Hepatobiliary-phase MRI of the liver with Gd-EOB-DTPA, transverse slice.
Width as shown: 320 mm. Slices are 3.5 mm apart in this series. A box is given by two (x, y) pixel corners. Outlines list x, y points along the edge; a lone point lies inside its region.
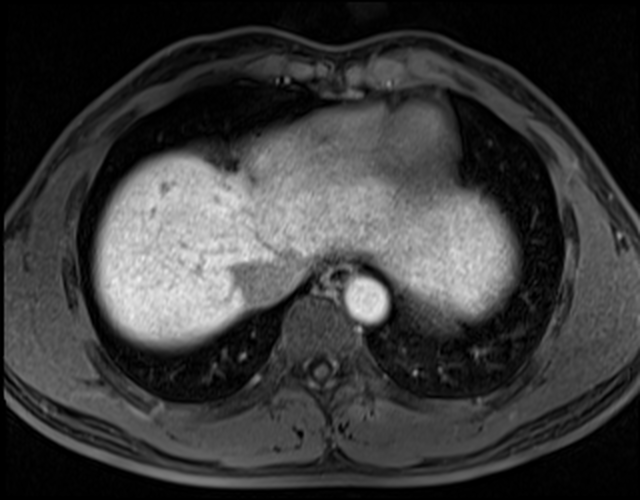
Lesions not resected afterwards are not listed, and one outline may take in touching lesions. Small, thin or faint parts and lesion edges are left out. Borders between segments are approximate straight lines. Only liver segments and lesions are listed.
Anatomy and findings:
- Segment II (left lateral section, superior): (298, 174)-(509, 311)
- Segment IV (left medial section): outline (276, 140) (285, 140) (291, 146) (307, 179) (297, 249) (272, 255) (235, 213) (206, 193) (172, 156) (191, 156) (209, 164) (222, 176) (253, 180) (258, 154)
- Segment VII (right posterior section, superior): outline (102, 232) (231, 272) (231, 283) (241, 296) (241, 309) (223, 325) (191, 341) (154, 343) (134, 337) (112, 319) (100, 291) (98, 256)
- Segment VIII (right anterior section, superior): outline (168, 156) (206, 194) (235, 214) (271, 255) (267, 259) (244, 261) (226, 271) (102, 231) (108, 208) (128, 178) (146, 164)
This slice passes through no resected lesion.